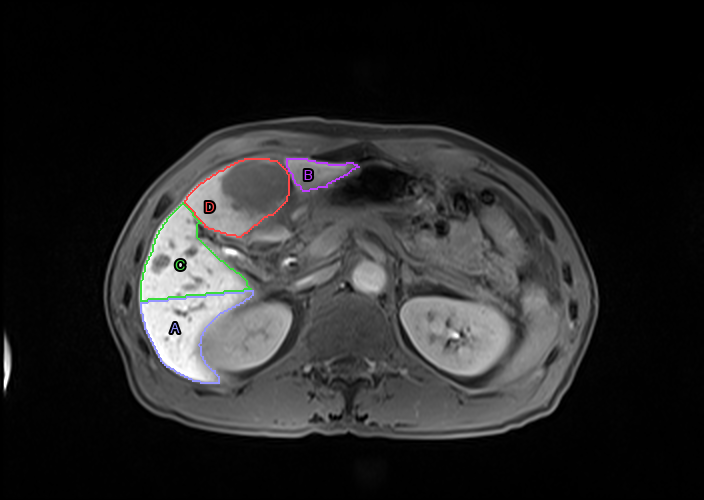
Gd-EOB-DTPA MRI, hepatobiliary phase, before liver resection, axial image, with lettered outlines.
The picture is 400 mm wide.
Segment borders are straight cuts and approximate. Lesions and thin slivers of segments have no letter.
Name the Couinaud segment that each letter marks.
A: segment 6
B: segment 3
C: segment 5
D: segment 4